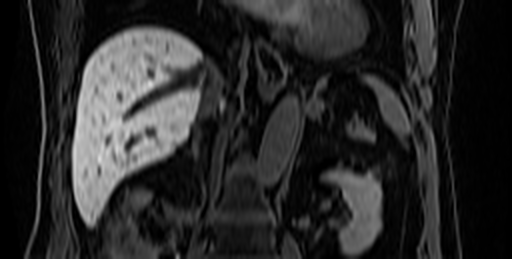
Liver MRI in the hepatobiliary phase after gadoxetic acid, coronal reformat.
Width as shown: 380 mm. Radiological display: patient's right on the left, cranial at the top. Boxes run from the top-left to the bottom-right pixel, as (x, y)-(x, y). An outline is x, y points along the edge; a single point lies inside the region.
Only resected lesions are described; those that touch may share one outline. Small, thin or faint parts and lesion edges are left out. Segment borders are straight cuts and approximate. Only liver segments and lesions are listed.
{"Couinaud segment VI": "(72, 105)-(197, 226)", "Couinaud segment VII": "(78, 24)-(201, 104)"}